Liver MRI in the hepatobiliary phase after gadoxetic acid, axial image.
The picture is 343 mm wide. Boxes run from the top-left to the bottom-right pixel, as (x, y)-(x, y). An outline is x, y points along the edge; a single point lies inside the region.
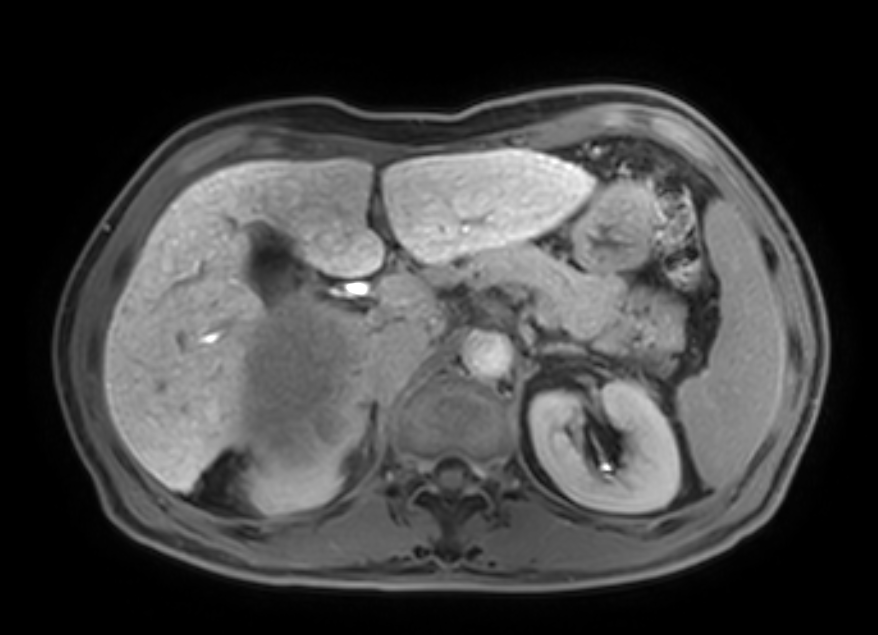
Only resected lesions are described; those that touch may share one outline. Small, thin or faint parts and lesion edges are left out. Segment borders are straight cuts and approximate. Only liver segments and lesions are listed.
Segment III (left lateral section, inferior): (379, 149)-(594, 260). Segment IV (left medial section): outline (295, 154) (357, 159) (371, 168) (374, 181) (364, 227) (386, 244) (386, 262) (378, 272) (331, 276) (305, 266) (219, 167) (257, 155). Segment V (right anterior section, inferior) is seen at outline (216, 166) (272, 234) (245, 258) (245, 274) (265, 308) (284, 297) (308, 297) (351, 310) (365, 330) (368, 354) (105, 334) (138, 245) (159, 207) (181, 184). Segment VI (right posterior section, inferior) is seen at (103, 335)-(371, 493). The focal liver lesion lies at (236, 297)-(366, 471), located in segment VI, extending into segment V, longest diameter 69 mm here, darker than the surrounding parenchyma.